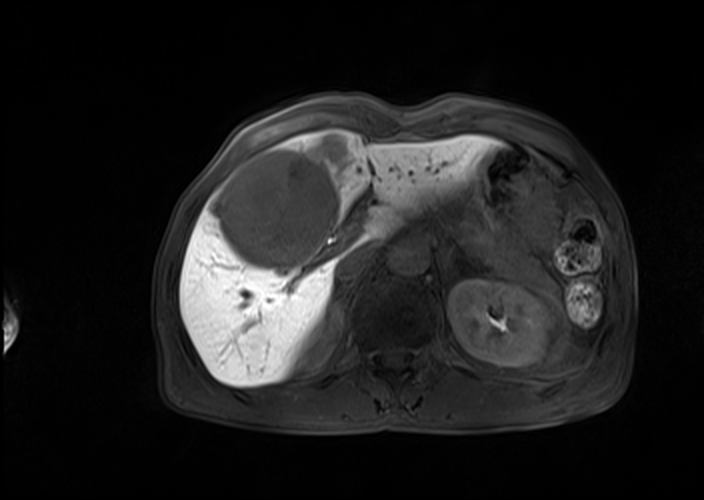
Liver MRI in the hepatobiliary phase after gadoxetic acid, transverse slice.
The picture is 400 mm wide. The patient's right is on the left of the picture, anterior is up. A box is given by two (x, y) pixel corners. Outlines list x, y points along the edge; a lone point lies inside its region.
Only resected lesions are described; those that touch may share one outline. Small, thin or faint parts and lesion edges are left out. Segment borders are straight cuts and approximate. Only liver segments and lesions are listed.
Couinaud segment I lies at outline (370, 206) (383, 206) (384, 210) (394, 216) (401, 216) (401, 225) (387, 239) (362, 239) (362, 232) (366, 231) (370, 217). Couinaud segment III lies at outline (456, 136) (483, 136) (493, 140) (495, 145) (477, 162) (471, 175) (449, 191) (397, 215) (384, 209) (376, 193) (374, 144) (417, 144). Couinaud segment IV occupies outline (328, 128) (343, 128) (359, 134) (363, 145) (373, 144) (375, 152) (375, 169) (372, 160) (367, 158) (369, 173) (375, 176) (375, 187) (370, 181) (353, 198) (337, 227) (256, 157) (298, 134). Couinaud segment V lies at outline (254, 158) (337, 228) (323, 246) (323, 263) (331, 262) (333, 271) (331, 275) (184, 321) (180, 309) (180, 276) (190, 238) (202, 221) (204, 206) (210, 198) (242, 164). Couinaud segment VI is seen at outline (326, 276) (331, 276) (331, 287) (321, 315) (303, 338) (281, 379) (259, 385) (232, 385) (212, 375) (188, 333) (186, 320). Lesion: outline (328, 132) (345, 134) (357, 158) (337, 180) (343, 200) (341, 217) (327, 232) (323, 247) (307, 263) (297, 267) (254, 267) (224, 239) (220, 218) (210, 211) (210, 206) (218, 199) (222, 188) (252, 160) (280, 148) (309, 148), in Couinaud segment V, partly also Couinaud segment IV, 91 mm across on this slice, hypointense relative to the liver.